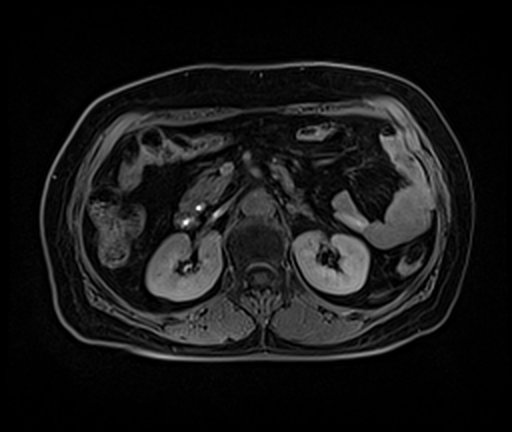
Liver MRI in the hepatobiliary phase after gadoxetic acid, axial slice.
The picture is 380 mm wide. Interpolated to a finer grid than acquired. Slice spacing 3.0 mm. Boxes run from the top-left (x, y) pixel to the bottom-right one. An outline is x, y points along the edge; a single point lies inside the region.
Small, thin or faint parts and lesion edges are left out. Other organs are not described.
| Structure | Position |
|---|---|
| right paraspinal musculature | outline 216,302 227,302 234,310 241,310 251,322 251,331 241,339 228,337 223,343 194,343 166,331 166,326 189,322 196,316 207,314 208,308 |
| left paraspinal musculature | outline 270,296 279,296 282,310 290,307 292,298 297,298 320,314 343,318 346,322 361,322 361,327 353,335 329,343 286,337 272,325 276,310 264,309 |